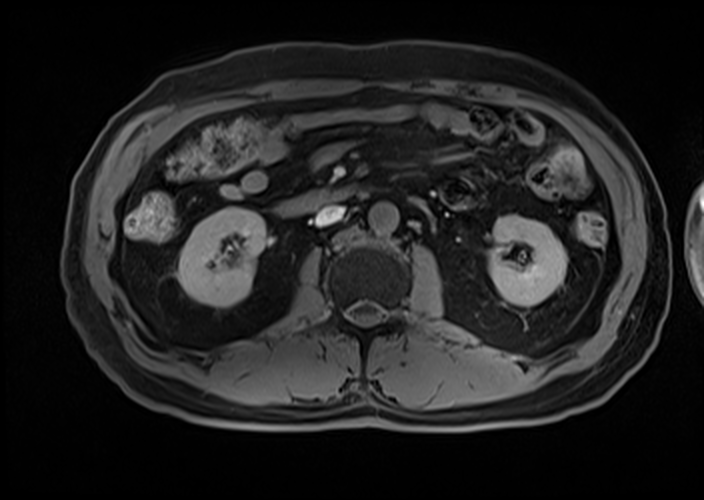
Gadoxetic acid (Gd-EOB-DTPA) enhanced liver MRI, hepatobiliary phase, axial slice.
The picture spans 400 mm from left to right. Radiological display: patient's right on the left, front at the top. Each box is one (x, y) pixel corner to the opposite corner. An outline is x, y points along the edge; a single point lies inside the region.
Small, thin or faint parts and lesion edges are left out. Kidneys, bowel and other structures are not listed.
The right back muscle group (paraspinal) occupies (212, 336) to (359, 401). The left back muscle group (paraspinal) is seen at (370, 338) to (525, 407).